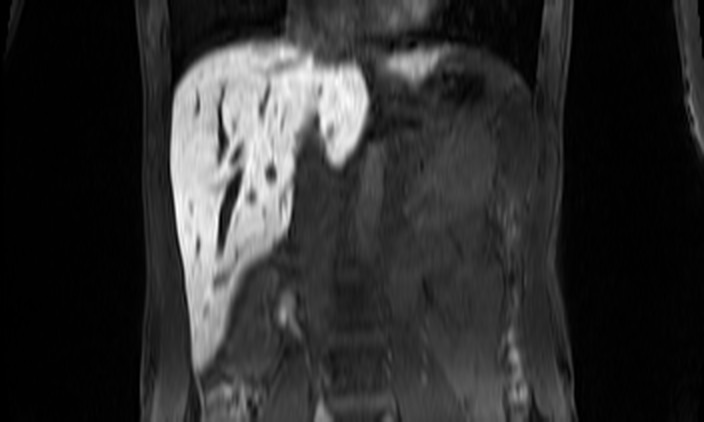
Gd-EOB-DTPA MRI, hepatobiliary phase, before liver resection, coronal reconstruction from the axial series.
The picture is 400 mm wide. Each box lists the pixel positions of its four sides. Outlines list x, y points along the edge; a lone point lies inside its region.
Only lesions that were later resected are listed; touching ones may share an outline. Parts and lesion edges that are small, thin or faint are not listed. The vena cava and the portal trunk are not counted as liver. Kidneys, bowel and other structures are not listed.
Liver: outline (233, 42) (278, 42) (313, 58) (354, 58) (369, 109) (361, 141) (340, 168) (320, 141) (320, 112) (311, 117) (293, 175) (289, 225) (272, 247) (247, 259) (237, 294) (227, 296) (233, 302) (223, 312) (227, 336) (195, 374) (170, 177) (172, 96) (193, 63) and box left=382, top=53, right=449, bottom=83. Spleen: left=502, top=90, right=533, bottom=189.